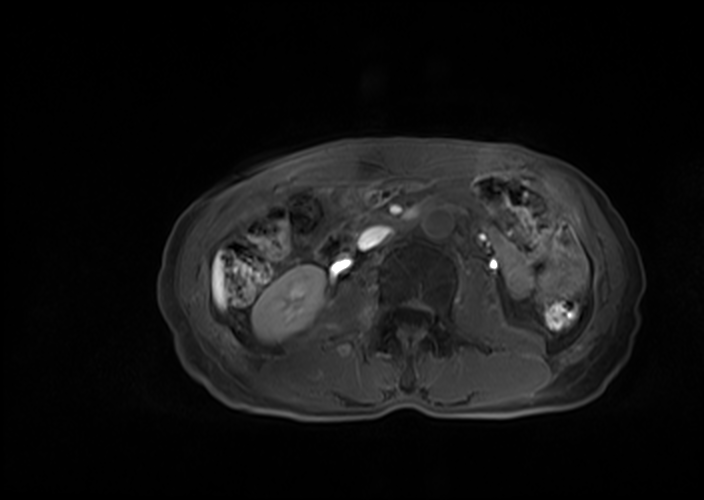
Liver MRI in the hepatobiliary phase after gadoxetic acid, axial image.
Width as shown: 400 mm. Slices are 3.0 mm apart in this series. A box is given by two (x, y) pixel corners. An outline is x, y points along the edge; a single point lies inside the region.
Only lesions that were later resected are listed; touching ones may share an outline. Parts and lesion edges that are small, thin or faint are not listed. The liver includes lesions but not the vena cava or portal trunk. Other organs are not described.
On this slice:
- Liver: outline (220, 252) (221, 252) (221, 291) (223, 292) (223, 309) (221, 307) (218, 307) (216, 305) (216, 302) (214, 301) (214, 258)
- Right paraspinal musculature: (313, 376)
- Left paraspinal musculature: outline (454, 350) (533, 360) (545, 370) (545, 379) (527, 393) (505, 401) (422, 399) (414, 391) (414, 368) (426, 354) (449, 356)
No resected lesion lies on this slice.